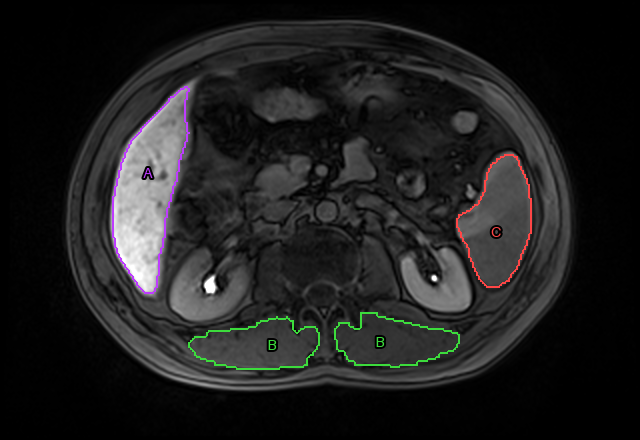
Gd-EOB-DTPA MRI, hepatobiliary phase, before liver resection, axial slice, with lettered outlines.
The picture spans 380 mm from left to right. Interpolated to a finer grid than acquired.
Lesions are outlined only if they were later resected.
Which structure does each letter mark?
A: liver
B: back muscle group (paraspinal)
C: spleen